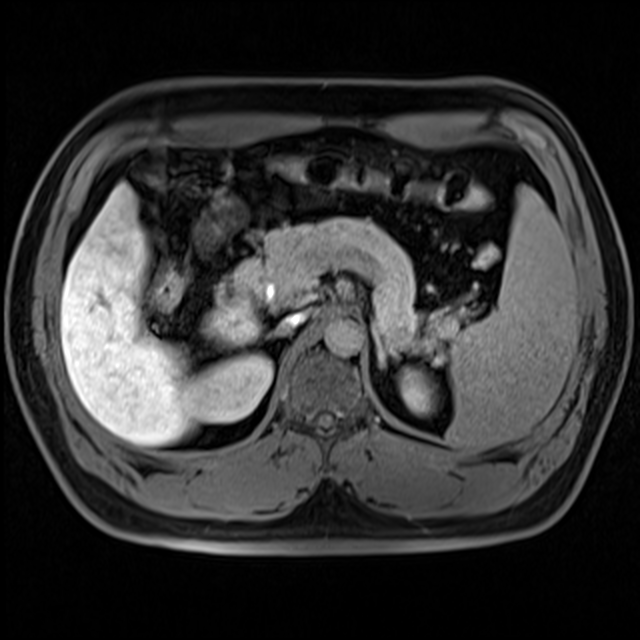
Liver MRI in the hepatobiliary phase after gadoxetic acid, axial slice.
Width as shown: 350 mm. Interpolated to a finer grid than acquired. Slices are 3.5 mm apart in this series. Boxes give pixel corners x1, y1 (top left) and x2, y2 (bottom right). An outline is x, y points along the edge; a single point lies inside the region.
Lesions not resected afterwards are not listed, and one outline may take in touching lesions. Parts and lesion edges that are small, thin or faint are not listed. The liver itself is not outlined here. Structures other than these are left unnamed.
The spleen lies at outline 522,186 533,192 559,228 569,258 575,300 573,357 547,411 521,435 481,445 450,443 446,434 454,417 456,342 500,307. The right paraspinal musculature is seen at outline 270,436 280,448 307,440 319,454 319,483 307,499 283,515 269,519 182,517 138,501 138,490 146,476 205,476 255,450. The left paraspinal musculature is seen at outline 362,434 368,442 381,438 420,458 456,470 486,464 515,464 523,478 525,497 483,515 408,517 376,511 356,495 352,484 342,479 336,469 336,450.